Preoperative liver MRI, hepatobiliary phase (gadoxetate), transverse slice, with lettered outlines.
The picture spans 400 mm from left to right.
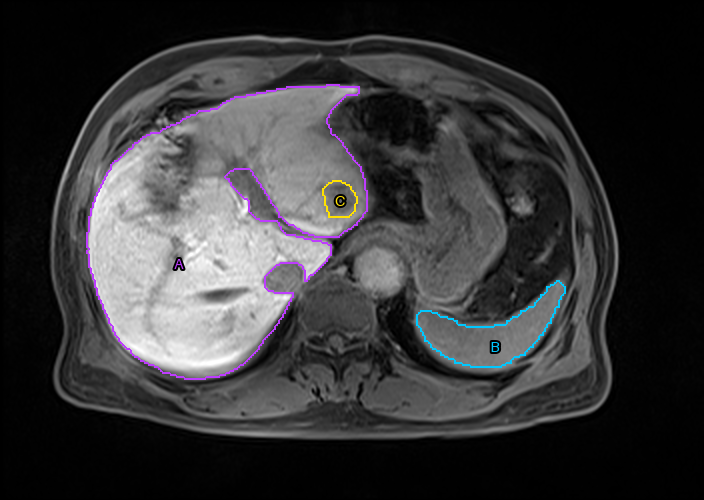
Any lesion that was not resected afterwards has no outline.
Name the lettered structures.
A: liver
B: spleen
C: hepatic lesion (later resected)